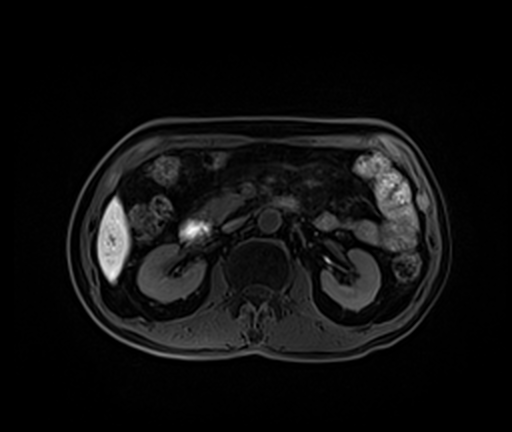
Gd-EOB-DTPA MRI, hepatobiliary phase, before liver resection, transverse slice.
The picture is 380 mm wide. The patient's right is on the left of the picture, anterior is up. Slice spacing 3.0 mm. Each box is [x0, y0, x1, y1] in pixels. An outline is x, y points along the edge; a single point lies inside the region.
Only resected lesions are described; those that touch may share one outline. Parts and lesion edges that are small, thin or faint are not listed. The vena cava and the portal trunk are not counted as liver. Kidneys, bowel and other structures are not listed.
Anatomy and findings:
- Liver: [98, 198, 127, 281]
- Right paraspinal muscle group (erector spinae): [154, 308, 247, 345]
- Left paraspinal muscle group (erector spinae): [262, 306, 361, 349]